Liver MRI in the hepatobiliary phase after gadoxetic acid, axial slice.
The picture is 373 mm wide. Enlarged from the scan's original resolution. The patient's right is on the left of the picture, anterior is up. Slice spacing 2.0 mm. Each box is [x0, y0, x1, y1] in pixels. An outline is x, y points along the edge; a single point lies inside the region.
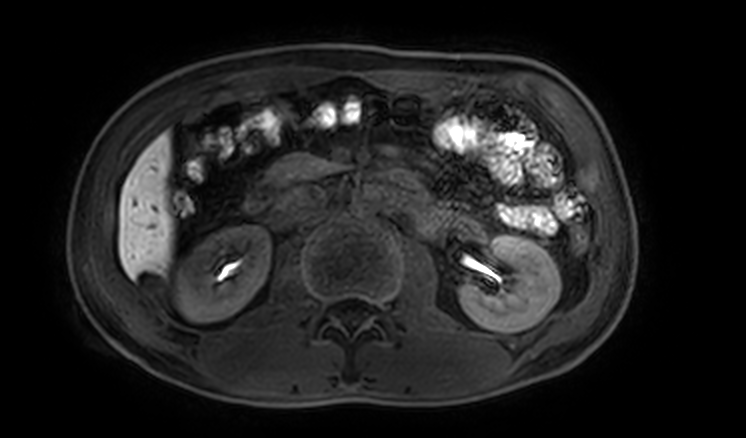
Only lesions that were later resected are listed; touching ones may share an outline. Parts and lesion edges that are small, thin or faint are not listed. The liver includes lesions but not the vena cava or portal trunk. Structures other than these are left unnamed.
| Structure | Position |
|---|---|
| liver | [120, 134, 171, 297] |
| right paraspinal muscle group (erector spinae) | [196, 322, 341, 393] |
| left paraspinal muscle group (erector spinae) | [356, 326, 509, 393] |
| liver lesion | [138, 270, 167, 293]; measuring 15 mm on this slice; darker than the surrounding parenchyma |